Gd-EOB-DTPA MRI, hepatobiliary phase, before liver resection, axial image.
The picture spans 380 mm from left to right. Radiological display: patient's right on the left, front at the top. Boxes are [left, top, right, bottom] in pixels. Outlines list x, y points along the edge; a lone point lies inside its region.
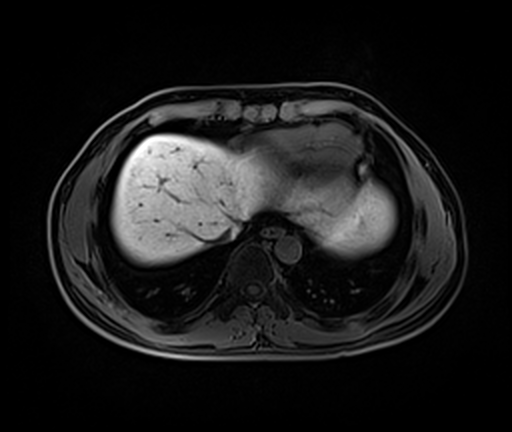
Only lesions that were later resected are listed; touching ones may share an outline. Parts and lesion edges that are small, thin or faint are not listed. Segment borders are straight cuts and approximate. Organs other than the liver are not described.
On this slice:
- S2: (350, 222)
- S4: (198, 164)
- S7: (151, 249)
- S8: (147, 201)
No resected lesion lies on this slice.